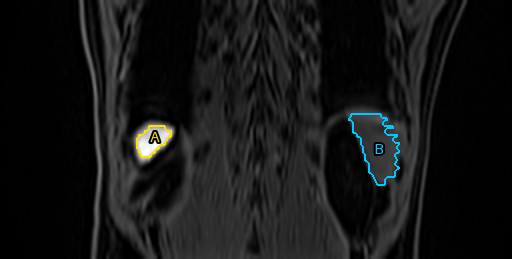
Preoperative liver MRI, hepatobiliary phase (gadoxetate), coronal reformatted image, with lettered outlines.
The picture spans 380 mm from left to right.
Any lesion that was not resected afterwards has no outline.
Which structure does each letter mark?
A: liver
B: spleen